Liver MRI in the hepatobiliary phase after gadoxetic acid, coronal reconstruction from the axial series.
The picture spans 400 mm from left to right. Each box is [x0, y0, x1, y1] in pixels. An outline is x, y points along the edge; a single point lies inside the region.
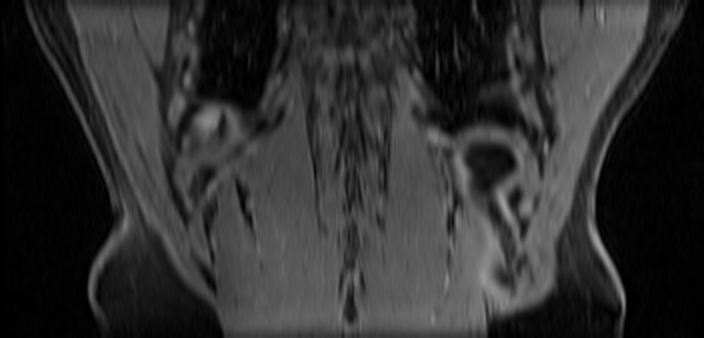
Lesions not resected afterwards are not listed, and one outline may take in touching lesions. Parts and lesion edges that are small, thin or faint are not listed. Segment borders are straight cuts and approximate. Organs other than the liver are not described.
Segment VII lies at (208, 117).